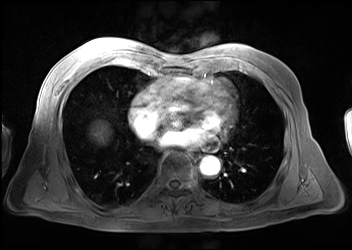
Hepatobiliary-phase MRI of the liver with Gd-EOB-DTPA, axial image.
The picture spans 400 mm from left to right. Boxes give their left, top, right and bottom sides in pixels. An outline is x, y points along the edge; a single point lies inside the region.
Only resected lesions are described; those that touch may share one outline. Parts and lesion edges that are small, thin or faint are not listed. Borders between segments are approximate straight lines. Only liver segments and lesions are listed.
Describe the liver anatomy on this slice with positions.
Segment 8: outline (96, 120) (102, 120) (107, 122) (112, 130) (112, 136) (110, 141) (102, 146) (92, 144) (86, 134) (88, 125).
This slice passes through no resected lesion.